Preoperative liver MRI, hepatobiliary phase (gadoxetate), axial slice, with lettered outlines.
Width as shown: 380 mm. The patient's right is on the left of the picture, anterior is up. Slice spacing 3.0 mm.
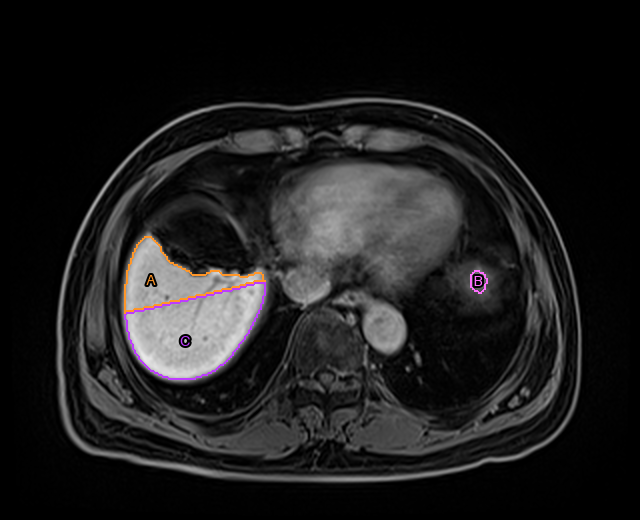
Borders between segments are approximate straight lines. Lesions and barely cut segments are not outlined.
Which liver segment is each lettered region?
A: segment VIII
B: segment II
C: segment VII